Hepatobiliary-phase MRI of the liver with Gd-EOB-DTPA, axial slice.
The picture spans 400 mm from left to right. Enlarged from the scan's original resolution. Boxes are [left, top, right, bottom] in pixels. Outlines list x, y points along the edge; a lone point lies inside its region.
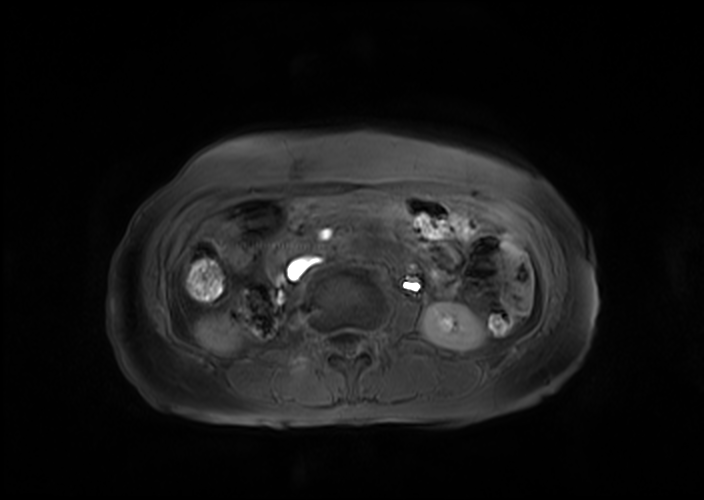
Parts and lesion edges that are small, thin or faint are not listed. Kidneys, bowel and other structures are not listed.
The right back muscle group (paraspinal) lies at (304, 383). The left back muscle group (paraspinal) lies at (443, 380).